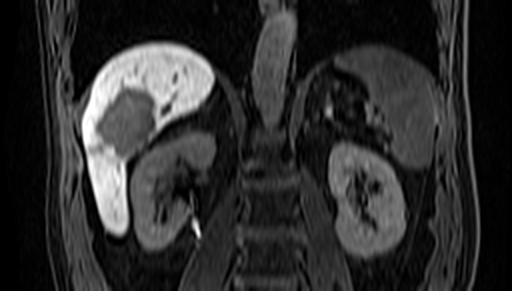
Liver MRI in the hepatobiliary phase after gadoxetic acid, coronal reconstruction from the axial series.
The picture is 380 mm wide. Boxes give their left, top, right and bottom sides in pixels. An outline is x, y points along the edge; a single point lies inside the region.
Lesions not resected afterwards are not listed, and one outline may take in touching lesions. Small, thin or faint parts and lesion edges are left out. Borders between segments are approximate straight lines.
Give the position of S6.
Outline (87, 105) (197, 105) (192, 112) (161, 128) (141, 146) (140, 153) (130, 153) (125, 158) (127, 225) (123, 233) (106, 229) (100, 217) (82, 136).
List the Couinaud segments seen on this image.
S6 and S7.
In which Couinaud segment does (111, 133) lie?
S6.
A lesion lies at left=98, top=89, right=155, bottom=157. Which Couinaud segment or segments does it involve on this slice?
S6, extending into S7.
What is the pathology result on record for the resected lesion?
Hepatocellular carcinoma.